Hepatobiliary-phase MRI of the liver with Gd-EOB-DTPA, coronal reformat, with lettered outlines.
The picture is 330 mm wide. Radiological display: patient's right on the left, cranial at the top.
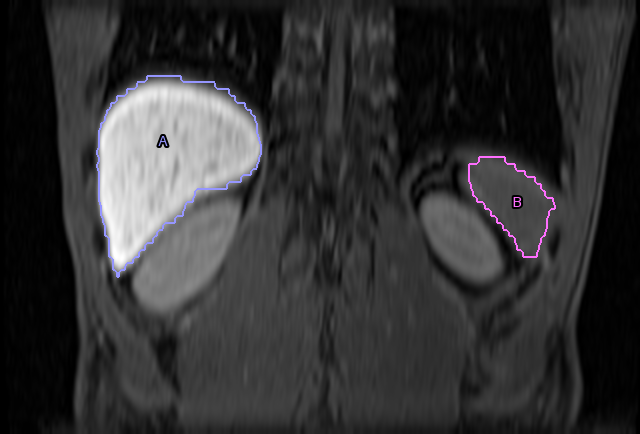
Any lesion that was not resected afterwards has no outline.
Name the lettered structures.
A: liver
B: spleen